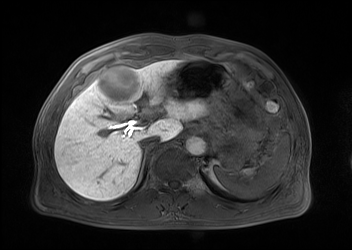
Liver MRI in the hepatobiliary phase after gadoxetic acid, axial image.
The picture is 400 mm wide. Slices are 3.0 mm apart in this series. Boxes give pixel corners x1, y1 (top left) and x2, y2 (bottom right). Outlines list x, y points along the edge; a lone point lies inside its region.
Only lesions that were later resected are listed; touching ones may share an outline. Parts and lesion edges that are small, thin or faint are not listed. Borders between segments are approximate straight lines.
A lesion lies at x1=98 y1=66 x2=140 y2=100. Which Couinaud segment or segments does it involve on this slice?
Segment IV.
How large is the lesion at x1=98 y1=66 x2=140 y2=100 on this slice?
About 50 mm.
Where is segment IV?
Outline 114,66 124,66 139,70 146,88 146,90 143,90 140,96 133,102 136,107 136,111 132,115 124,118 120,118 108,108 105,110 81,94 93,85 94,82 105,70.
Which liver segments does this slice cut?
Segments I, III, IV, VII and VIII.
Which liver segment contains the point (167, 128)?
Segment I.